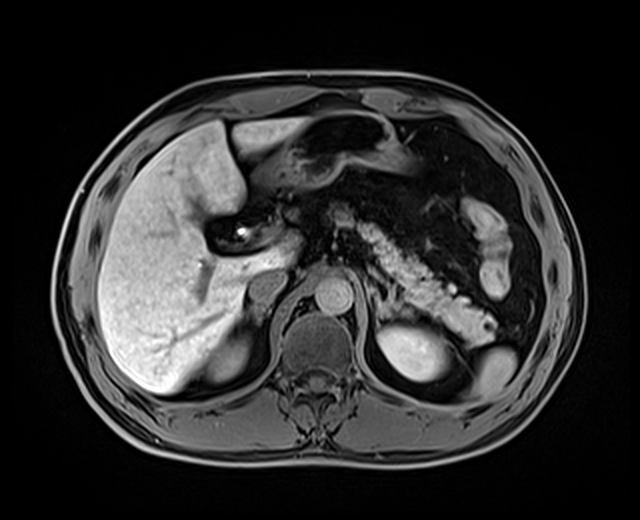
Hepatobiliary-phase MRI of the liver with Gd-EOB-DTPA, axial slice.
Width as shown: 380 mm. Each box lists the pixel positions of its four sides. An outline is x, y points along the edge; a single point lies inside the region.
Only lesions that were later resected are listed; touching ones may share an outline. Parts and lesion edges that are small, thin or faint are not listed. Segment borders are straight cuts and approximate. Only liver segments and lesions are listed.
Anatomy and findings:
- Segment I: left=254, top=248, right=289, bottom=271
- Segment III: left=234, top=118, right=305, bottom=151
- Segment IV: outline (208, 122) (221, 122) (229, 155) (243, 184) (237, 205) (229, 211) (212, 211) (199, 201) (190, 201) (144, 167) (172, 140)
- Segment V: outline (144, 168) (191, 202) (191, 221) (199, 228) (205, 247) (214, 258) (253, 258) (255, 273) (241, 293) (100, 317) (98, 284) (114, 216) (126, 190)
- Segment VI: outline (242, 292) (237, 317) (173, 391) (160, 393) (142, 387) (118, 367) (108, 349) (100, 318)